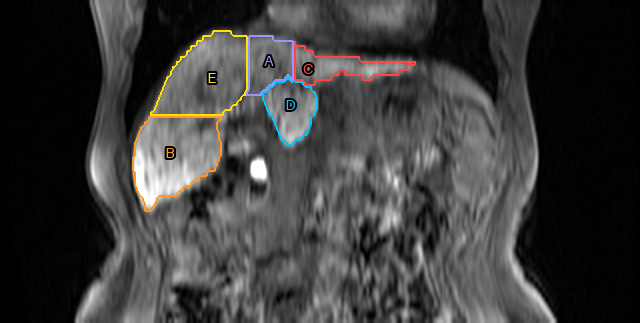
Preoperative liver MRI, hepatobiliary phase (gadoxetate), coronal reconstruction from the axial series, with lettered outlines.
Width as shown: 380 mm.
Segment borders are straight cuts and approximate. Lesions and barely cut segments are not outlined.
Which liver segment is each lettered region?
A: segment IV (left medial section)
B: segment V (right anterior section, inferior)
C: segment II (left lateral section, superior)
D: segment I (caudate lobe)
E: segment VIII (right anterior section, superior)